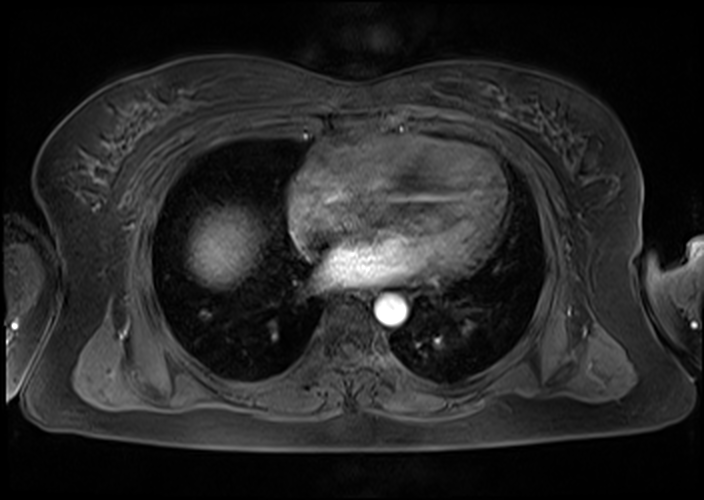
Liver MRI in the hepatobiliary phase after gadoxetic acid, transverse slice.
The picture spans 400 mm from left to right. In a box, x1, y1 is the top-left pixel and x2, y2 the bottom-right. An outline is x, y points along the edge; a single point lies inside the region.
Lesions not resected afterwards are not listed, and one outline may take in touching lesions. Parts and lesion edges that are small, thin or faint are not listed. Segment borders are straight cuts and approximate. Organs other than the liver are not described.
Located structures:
- Couinaud segment VII: outline 196,236 255,242 255,259 249,269 231,283 210,281 194,263
- Couinaud segment VIII: outline 216,210 231,210 232,212 241,214 253,228 255,241 240,241 239,239 224,239 223,237 196,235 196,228 198,227 198,224 202,220 205,220 208,214 211,214
- Liver lesion: outline 230,216 241,216 253,230 253,251 235,277 204,275 194,261 194,244 210,224; in Couinaud segment VII, partly also Couinaud segment VIII; longest diameter 40 mm here